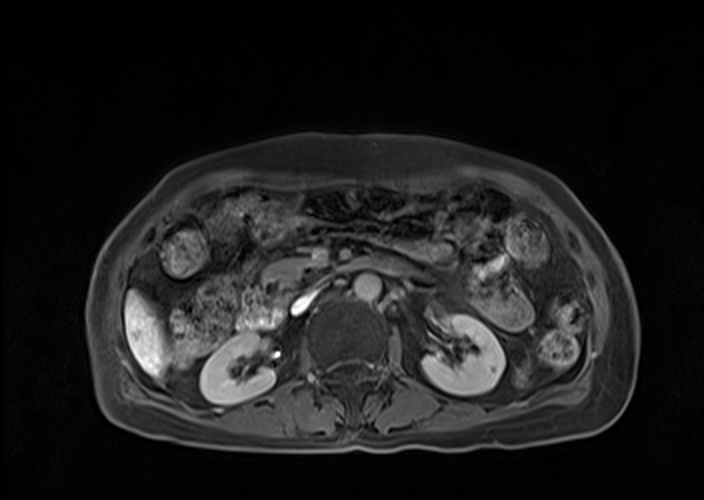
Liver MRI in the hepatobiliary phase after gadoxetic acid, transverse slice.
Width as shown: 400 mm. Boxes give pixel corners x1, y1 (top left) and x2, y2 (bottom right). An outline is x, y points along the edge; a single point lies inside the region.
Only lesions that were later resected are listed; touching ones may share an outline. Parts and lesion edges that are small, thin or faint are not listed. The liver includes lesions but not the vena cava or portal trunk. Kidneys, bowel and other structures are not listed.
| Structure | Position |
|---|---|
| liver | x1=124 y1=290 x2=163 y2=377 |
| right paraspinal muscle group | x1=222 y1=392 x2=345 y2=435 |
| left paraspinal muscle group | x1=364 y1=392 x2=483 y2=431 |